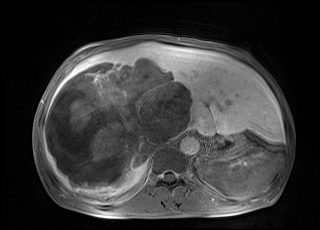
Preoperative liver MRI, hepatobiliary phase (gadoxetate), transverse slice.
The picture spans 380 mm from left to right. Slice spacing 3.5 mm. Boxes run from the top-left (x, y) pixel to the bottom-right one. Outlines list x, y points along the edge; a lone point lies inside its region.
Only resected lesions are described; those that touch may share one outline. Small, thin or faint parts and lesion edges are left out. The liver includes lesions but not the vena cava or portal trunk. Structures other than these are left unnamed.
The liver lies at (42, 41) to (286, 195). The spleen is seen at (198, 152) to (283, 195). The hepatic lesion is seen at (45, 56) to (191, 192), 185 mm across on this slice, darker than the surrounding parenchyma.